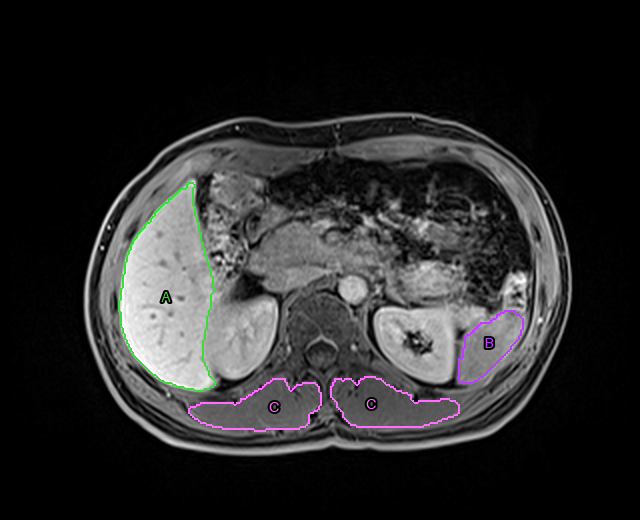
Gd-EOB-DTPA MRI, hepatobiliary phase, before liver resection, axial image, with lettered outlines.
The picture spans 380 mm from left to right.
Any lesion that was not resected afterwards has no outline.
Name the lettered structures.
A: liver
B: spleen
C: paraspinal muscle group